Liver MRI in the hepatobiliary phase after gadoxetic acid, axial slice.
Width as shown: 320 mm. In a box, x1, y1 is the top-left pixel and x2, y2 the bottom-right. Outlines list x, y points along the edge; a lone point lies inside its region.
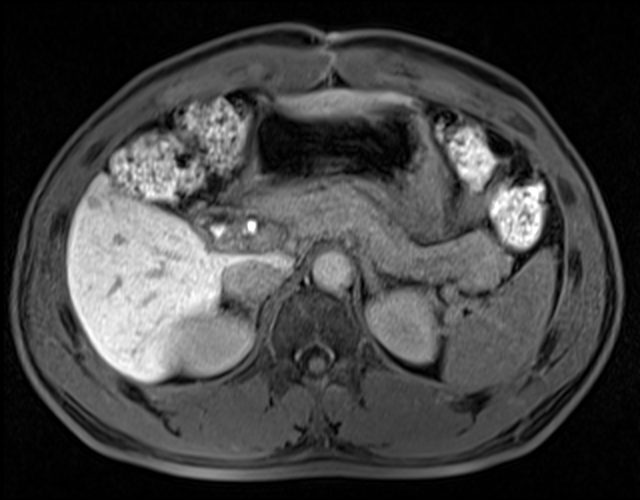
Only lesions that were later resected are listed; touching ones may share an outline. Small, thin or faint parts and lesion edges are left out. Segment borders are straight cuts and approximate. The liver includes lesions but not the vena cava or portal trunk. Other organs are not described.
The liver occupies x1=68 y1=176 x2=229 y2=381 and x1=282 y1=90 x2=401 y2=115. The spleen lies at outline 544,250 553,256 553,293 535,345 511,375 489,387 462,389 448,383 444,379 448,338 464,320 483,312 496,296 501,296 502,290. The right paraspinal muscle group is seen at x1=168 y1=376 x2=309 y2=451. The left paraspinal muscle group lies at x1=326 y1=370 x2=471 y2=451. Liver lesion: x1=86 y1=194 x2=101 y2=211, in segment V, longest diameter 9 mm here, hypointense relative to the liver.